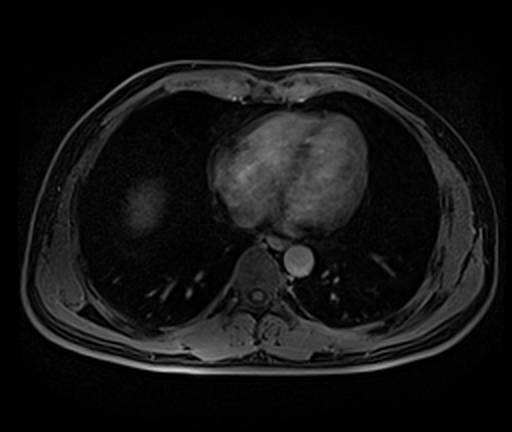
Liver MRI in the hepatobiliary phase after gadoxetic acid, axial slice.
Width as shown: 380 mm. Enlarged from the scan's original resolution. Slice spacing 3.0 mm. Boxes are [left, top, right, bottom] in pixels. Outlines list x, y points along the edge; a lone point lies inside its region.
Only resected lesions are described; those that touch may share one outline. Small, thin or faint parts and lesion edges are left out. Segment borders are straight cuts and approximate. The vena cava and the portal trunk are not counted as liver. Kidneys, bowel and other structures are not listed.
The liver is seen at [130, 190, 159, 227].
No lesion that was later resected is cut by this slice.